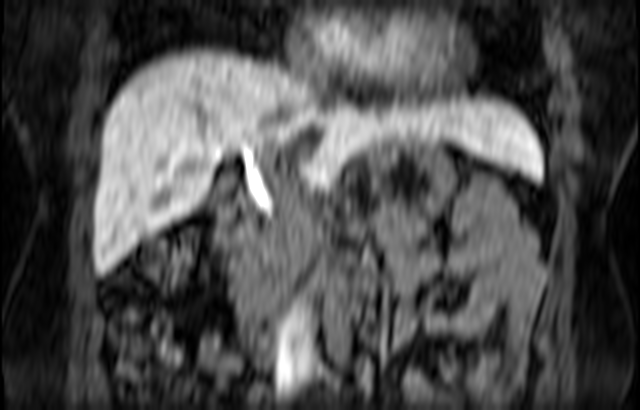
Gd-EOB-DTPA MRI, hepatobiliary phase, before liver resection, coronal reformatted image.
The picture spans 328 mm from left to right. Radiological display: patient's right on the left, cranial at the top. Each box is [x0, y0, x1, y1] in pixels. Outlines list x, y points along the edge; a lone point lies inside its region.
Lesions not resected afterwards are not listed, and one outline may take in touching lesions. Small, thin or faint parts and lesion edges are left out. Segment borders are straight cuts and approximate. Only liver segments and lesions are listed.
Couinaud segment I: outline 310,124 311,135 309,141 311,144 317,144 319,150 324,150 325,156 301,157 298,155 298,151 294,148 292,142 280,142 281,137 294,137 297,130 308,130 and outline 299,164 336,164 339,176 333,189 307,190 302,182 302,172 298,169. Couinaud segment II: outline 463,96 490,96 493,103 524,109 543,156 471,156 454,142 379,142 354,157 326,156 318,148 324,141 316,128 318,103 434,109 437,103 460,103. Couinaud segment III occupies outline 303,157 352,157 353,162 347,163 344,170 339,170 336,163 302,163 and outline 489,157 544,157 543,169 547,182 529,183 526,177 519,177 516,170 509,170 506,163 489,163. Couinaud segment IV lies at outline 281,75 298,75 301,82 317,83 309,97 311,103 317,103 317,114 314,129 310,123 308,129 297,129 294,136 281,136 276,142 276,131 280,117 284,114 280,107. Couinaud segment V: outline 100,157 219,158 213,182 206,184 199,203 187,217 173,218 169,230 163,231 160,238 141,238 135,251 127,252 118,265 111,265 104,279 99,279 94,271 96,254 92,251. Couinaud segment VIII occupies outline 171,48 236,48 239,55 254,55 257,62 275,62 271,73 279,76 283,110 275,148 239,149 236,156 220,157 100,156 104,117 122,83 143,62 168,55.